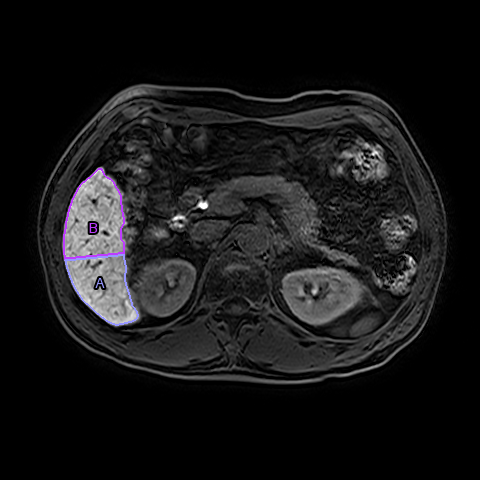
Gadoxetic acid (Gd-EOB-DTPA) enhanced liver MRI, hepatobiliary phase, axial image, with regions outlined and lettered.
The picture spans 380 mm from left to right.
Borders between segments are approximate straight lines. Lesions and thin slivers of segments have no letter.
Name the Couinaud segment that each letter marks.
A: segment VI (right posterior section, inferior)
B: segment V (right anterior section, inferior)